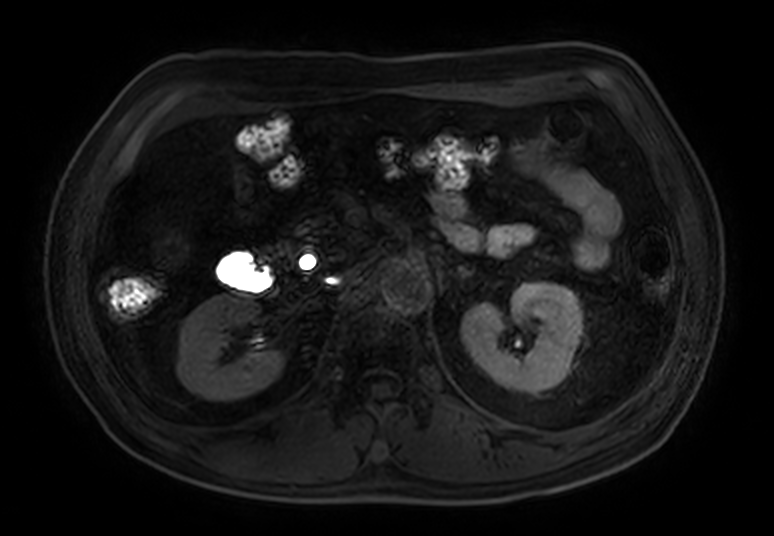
Hepatobiliary-phase MRI of the liver with Gd-EOB-DTPA, transverse slice.
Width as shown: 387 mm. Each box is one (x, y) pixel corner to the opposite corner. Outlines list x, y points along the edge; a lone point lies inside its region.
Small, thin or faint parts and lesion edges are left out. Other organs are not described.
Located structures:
- Right paraspinal muscle group: (210, 406) to (373, 479)
- Left paraspinal muscle group: (386, 396) to (555, 477)